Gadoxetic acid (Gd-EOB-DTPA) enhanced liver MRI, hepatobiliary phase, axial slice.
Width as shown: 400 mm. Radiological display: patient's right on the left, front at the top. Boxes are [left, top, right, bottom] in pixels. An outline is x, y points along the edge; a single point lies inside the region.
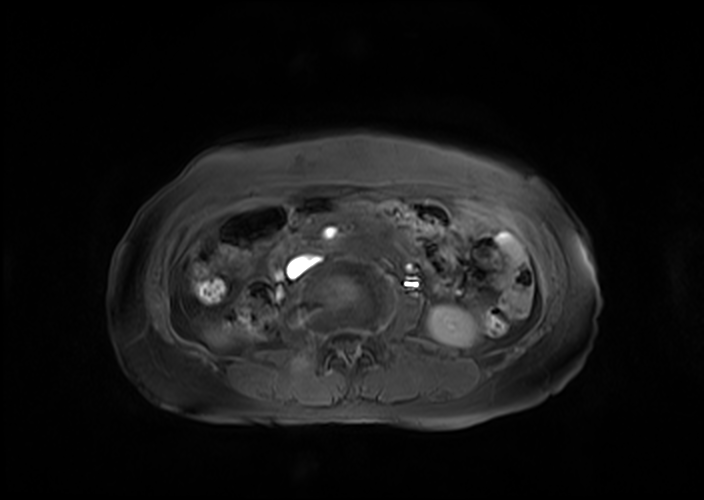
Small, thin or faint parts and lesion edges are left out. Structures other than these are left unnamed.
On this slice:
- Right paraspinal muscle group: outline 238,362 272,372 305,362 316,378 324,372 337,374 343,389 327,405 300,403 293,397 280,401 273,395 262,399 238,391 226,381 228,368
- Left paraspinal muscle group: (407, 376)